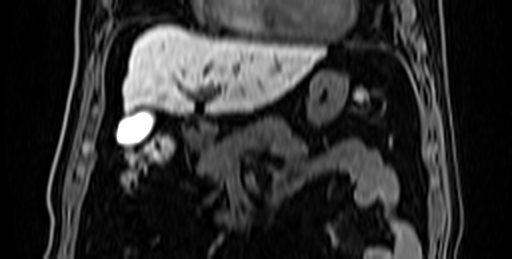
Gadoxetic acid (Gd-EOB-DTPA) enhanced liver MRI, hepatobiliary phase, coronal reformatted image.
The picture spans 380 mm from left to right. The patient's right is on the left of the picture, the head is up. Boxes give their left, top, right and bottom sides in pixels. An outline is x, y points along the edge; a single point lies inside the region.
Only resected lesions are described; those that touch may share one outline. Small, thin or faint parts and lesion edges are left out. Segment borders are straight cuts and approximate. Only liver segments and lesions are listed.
Segment II is seen at (234, 64). Segment III lies at (234, 98). Segment IV lies at (168, 63).